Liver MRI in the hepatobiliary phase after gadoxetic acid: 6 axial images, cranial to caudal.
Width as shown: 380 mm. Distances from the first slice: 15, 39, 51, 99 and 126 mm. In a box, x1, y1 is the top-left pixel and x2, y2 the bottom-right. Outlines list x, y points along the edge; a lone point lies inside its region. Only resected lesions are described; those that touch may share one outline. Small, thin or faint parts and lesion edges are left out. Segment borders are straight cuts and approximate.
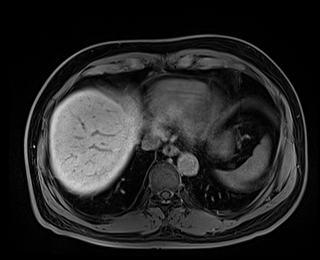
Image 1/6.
Shows Couinaud segments IV, VII and VIII.
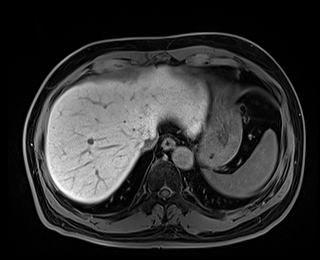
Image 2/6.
Shows Couinaud segments II, IV, VII and VIII.
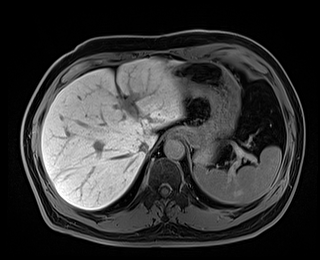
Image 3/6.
Shows Couinaud segments I, II, IV, VII and VIII.
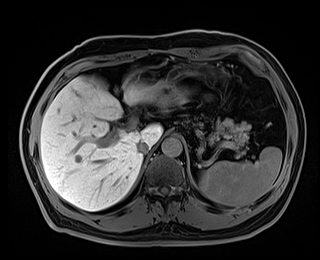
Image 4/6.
Shows Couinaud segments I, III, IV, VII and VIII. Hepatic lesion at x1=74 y1=154 x2=82 y2=163, lying in Couinaud segment VIII, measuring 13 mm on this slice, darker than the surrounding parenchyma.
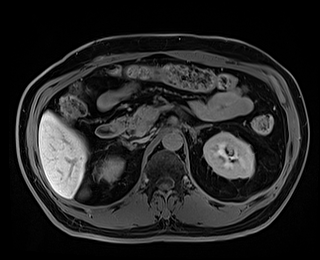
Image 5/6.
Shows Couinaud segments V and VI.
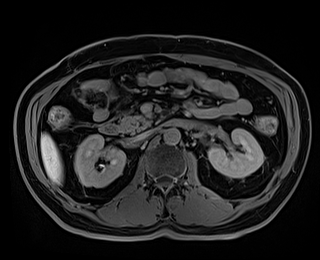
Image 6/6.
Shows the liver.
Impression: hepatic lesion in Couinaud segment VIII, up to 13 mm across; later resected. Histology of the resected specimen: hepatocellular carcinoma. Pathology of the surrounding liver: fibrosis or cirrhosis.